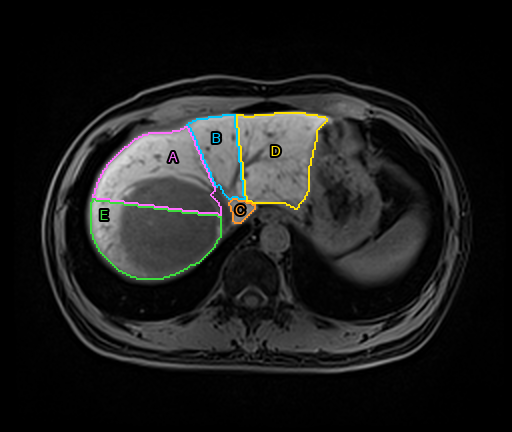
Hepatobiliary-phase MRI of the liver with Gd-EOB-DTPA, axial slice, with lettered outlines.
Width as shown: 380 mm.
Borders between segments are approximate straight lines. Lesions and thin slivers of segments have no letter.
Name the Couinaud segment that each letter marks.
A: S8
B: S4
C: S1
D: S2
E: S7